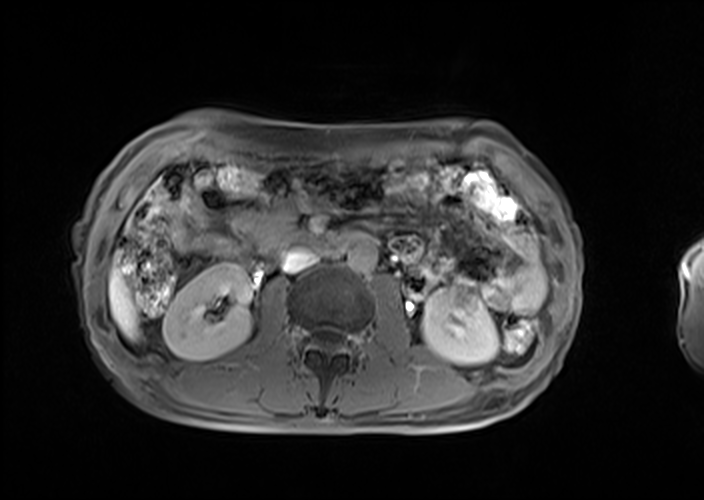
Preoperative liver MRI, hepatobiliary phase (gadoxetate), axial slice.
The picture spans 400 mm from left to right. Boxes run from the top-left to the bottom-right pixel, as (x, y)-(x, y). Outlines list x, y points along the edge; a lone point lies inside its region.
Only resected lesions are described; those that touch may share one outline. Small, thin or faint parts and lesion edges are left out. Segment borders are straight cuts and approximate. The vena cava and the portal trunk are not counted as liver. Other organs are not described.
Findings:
- Liver: outline (118, 248) (121, 248) (119, 250) (119, 275) (123, 278) (125, 287) (133, 300) (135, 315) (139, 320) (139, 339) (128, 339) (126, 332) (120, 327) (114, 315) (114, 308) (110, 301) (112, 256)
- Right paraspinal musculature: (271, 385)
- Left paraspinal musculature: (330, 362)-(461, 415)
No lesion that was later resected is cut by this slice.